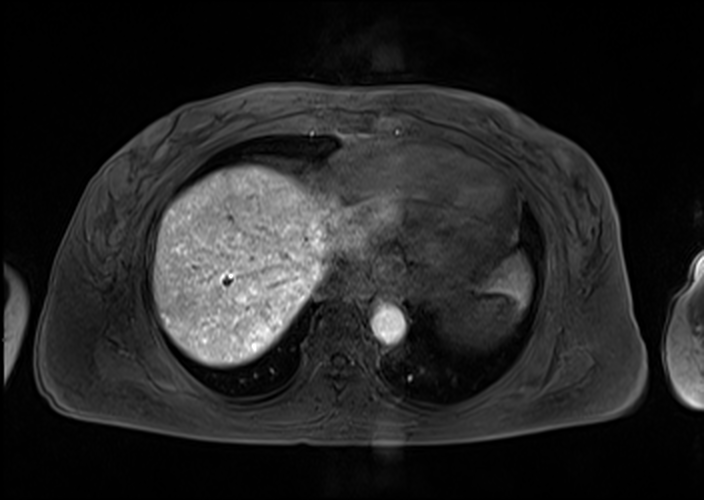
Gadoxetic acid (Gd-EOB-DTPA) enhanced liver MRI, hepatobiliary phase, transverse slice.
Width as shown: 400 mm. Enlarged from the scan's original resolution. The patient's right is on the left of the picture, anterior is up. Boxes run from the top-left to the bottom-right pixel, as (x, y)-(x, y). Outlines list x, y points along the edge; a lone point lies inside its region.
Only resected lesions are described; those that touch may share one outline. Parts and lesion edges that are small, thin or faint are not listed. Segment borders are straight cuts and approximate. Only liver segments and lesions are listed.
Segment IV occupies outline (238, 162) (275, 166) (301, 178) (323, 196) (331, 249) (321, 277) (160, 229) (166, 208) (192, 182). Segment VII is seen at outline (308, 296) (307, 303) (281, 339) (257, 359) (237, 367) (210, 367) (190, 359) (176, 347) (162, 325) (166, 320). Segment VIII lies at outline (158, 230) (319, 278) (319, 281) (307, 297) (162, 321) (154, 303) (154, 250).
This slice passes through no resected lesion.